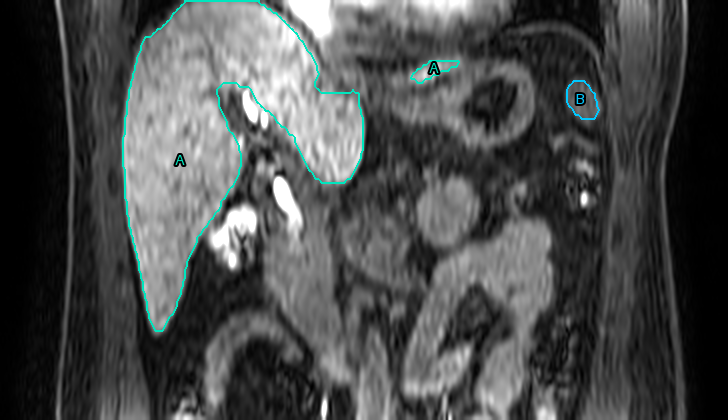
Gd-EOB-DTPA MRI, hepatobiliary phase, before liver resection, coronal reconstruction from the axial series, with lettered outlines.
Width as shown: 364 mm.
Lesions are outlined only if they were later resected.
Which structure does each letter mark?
A: liver
B: spleen